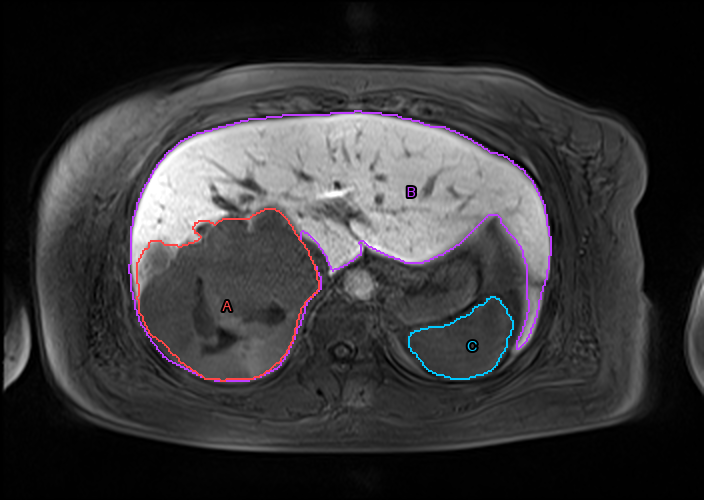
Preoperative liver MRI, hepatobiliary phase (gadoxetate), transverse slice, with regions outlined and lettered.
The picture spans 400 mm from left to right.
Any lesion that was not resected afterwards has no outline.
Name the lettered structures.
A: hepatic lesion (later resected)
B: liver
C: spleen